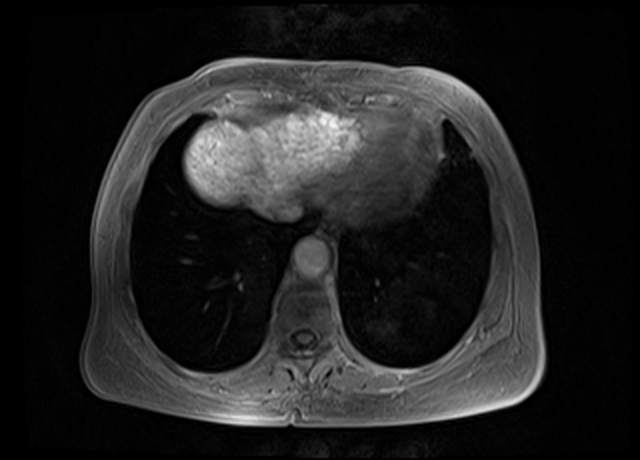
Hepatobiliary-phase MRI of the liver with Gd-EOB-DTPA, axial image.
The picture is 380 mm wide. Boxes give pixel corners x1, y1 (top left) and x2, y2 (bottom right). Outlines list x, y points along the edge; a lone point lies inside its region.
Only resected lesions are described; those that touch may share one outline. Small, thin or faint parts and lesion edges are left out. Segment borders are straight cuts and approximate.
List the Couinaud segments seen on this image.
Segments II, IV and VIII.
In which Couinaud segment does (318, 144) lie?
Segment II.
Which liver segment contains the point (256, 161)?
Segment IV.